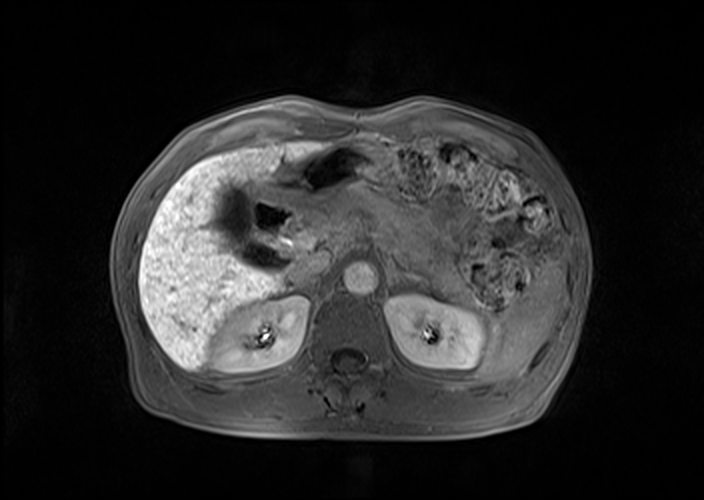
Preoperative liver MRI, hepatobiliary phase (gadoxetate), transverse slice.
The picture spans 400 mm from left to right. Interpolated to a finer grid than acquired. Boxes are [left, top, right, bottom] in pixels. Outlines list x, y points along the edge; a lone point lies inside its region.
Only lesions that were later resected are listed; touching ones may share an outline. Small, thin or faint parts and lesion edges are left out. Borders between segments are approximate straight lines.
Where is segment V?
Outline 184,174 213,196 207,225 219,234 223,251 267,275 144,311 138,285 142,248 160,204.
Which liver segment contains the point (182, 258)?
Segment V.
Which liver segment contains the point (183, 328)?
Segment VI.
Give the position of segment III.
Outline 290,142 331,142 331,145 323,153 312,155 301,163 290,163 280,151.
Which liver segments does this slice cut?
Segments III, IV, V and VI.